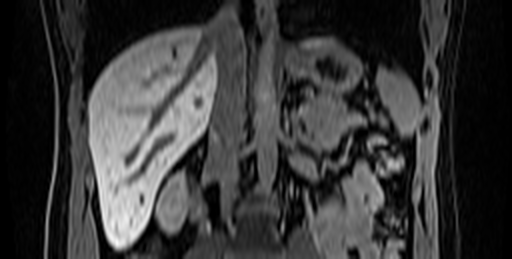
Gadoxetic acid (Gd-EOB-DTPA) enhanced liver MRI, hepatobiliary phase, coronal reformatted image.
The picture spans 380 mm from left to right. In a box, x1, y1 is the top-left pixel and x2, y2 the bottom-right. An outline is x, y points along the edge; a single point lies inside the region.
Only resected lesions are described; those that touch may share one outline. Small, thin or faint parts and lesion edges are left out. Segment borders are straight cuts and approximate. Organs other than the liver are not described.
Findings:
- Segment V (right anterior section, inferior): outline 172,101 195,101 196,105 201,105 202,101 211,101 211,108 207,113 202,112 200,108 182,108 180,104 172,104
- Segment VI (right posterior section, inferior): outline 90,101 171,101 172,105 180,105 182,109 200,109 202,113 207,114 205,128 165,171 153,195 149,217 143,229 122,250 117,250 112,245 104,229 96,167 90,148
- Segment VII (right posterior section, superior): outline 171,28 200,28 201,43 194,56 182,56 162,72 145,74 141,91 155,100 90,100 96,82 116,57 137,40 145,40 155,32 169,32
- Segment VIII (right anterior section, superior): outline 199,52 211,53 215,57 217,83 212,100 156,100 154,96 147,96 142,91 142,82 147,73 162,73 174,61 180,61 182,57 194,57
This slice passes through no resected lesion.